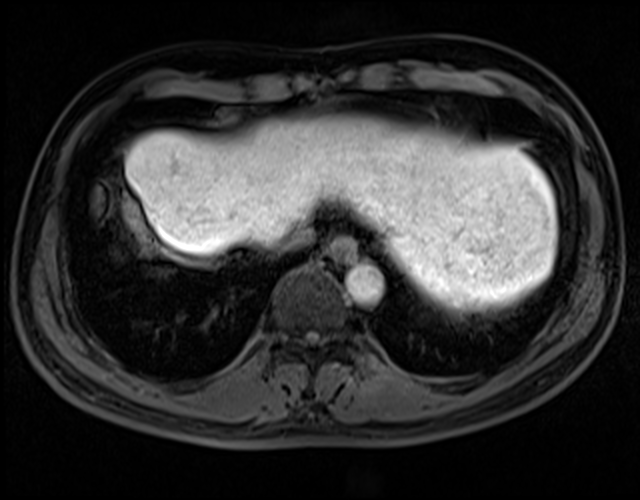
Gd-EOB-DTPA MRI, hepatobiliary phase, before liver resection, axial slice.
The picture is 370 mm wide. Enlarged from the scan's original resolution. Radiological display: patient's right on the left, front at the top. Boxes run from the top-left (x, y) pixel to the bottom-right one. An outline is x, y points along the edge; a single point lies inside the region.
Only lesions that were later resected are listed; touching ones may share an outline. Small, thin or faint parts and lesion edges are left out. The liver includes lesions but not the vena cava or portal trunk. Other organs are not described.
{"liver": "(126, 118) to (555, 307)"}
This slice passes through no resected lesion.